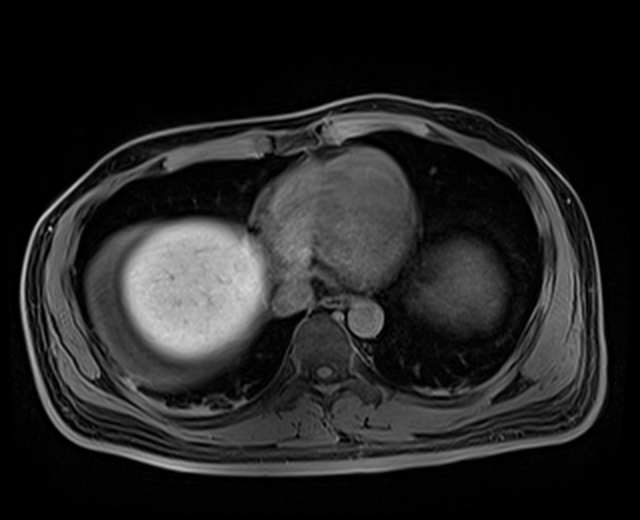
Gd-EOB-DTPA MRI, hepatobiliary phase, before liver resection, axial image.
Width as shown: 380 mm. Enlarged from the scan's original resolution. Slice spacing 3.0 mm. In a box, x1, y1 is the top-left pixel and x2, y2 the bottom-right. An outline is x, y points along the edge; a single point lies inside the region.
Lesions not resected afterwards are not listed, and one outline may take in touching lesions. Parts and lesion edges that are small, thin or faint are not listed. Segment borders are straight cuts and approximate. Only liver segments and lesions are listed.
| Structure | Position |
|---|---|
| segment IV (left medial section) | outline 184,222 219,224 245,240 259,262 261,283 250,281 162,229 |
| segment VII (right posterior section, superior) | x1=144 y1=326 x2=247 y2=357 |
| segment VIII (right anterior section, superior) | outline 160,230 261,288 255,311 247,325 204,325 165,331 140,329 126,301 126,266 130,258 |